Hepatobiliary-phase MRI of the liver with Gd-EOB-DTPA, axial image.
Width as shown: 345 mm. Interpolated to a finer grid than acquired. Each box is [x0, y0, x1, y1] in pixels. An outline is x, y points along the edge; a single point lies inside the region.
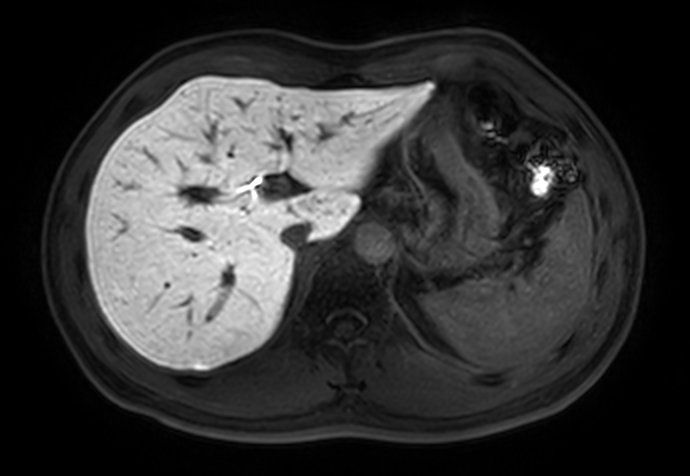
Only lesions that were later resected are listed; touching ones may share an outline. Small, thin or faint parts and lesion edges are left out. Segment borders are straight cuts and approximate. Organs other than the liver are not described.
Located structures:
- Segment I (caudate lobe): [280, 188, 359, 239]
- Segment III (left lateral section, inferior): [286, 84, 431, 189]
- Segment IV (left medial section): outline 204,76 253,78 285,88 289,131 282,131 279,139 289,154 289,167 248,177 166,103 184,84
- Segment VII (right posterior section, superior): [88, 232, 293, 369]
- Segment VIII (right anterior section, superior): outline 164,104 247,176 241,186 244,196 279,204 287,224 281,231 86,235 90,194 104,158 130,126
No resected lesion lies on this slice.